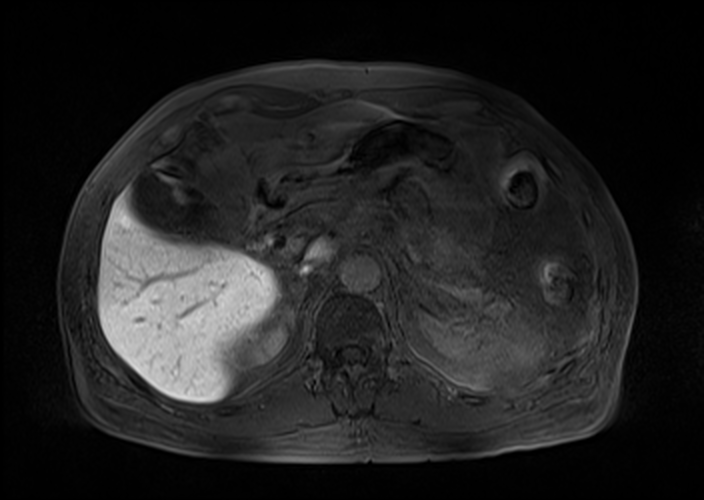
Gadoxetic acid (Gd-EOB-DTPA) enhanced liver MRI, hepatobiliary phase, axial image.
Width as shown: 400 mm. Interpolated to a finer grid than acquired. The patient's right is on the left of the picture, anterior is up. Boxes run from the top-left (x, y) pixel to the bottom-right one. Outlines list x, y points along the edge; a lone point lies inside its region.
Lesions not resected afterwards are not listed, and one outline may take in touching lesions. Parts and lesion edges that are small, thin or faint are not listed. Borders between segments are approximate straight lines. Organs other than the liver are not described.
Segment V (right anterior section, inferior): outline 120,200 125,213 160,242 237,252 261,264 271,274 273,285 104,329 100,305 102,244 110,214. Segment VI (right posterior section, inferior) occupies outline 274,284 275,297 267,311 225,348 221,363 227,376 227,389 213,401 188,401 160,391 116,351 104,331.